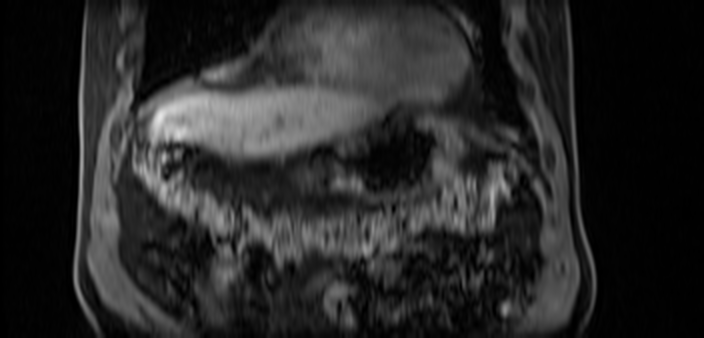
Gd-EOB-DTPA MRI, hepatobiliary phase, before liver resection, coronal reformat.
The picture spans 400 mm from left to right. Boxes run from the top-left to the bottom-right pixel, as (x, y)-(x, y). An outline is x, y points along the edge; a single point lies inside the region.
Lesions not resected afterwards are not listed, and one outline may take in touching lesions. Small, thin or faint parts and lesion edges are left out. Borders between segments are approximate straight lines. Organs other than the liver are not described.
Couinaud segment II is seen at outline (253, 95) (342, 95) (345, 100) (364, 100) (361, 109) (377, 114) (359, 120) (356, 126) (347, 126) (340, 136) (333, 136) (330, 142) (320, 142) (308, 152) (228, 152) (224, 133) (234, 130) (236, 101) (250, 100). Couinaud segment III lies at outline (228, 153) (284, 153) (285, 157) (261, 157) (258, 163) (231, 163). Couinaud segment IV is seen at outline (163, 95) (232, 95) (235, 101) (233, 130) (223, 133) (227, 152) (213, 152) (210, 147) (199, 147) (197, 142) (151, 142) (148, 122) (152, 120) (154, 107) (162, 104).
No resected lesion lies on this slice.